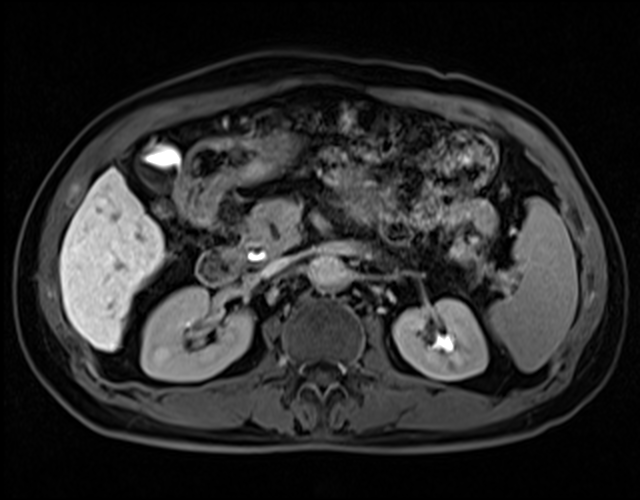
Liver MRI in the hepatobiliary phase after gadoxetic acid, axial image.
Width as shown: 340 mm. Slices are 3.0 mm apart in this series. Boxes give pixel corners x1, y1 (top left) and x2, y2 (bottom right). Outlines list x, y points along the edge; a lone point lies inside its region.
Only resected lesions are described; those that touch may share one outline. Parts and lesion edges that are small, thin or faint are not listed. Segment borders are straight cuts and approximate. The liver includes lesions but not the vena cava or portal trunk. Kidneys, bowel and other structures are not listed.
Liver: x1=60 y1=168 x2=163 y2=349. The spleen lies at x1=490 y1=200 x2=575 y2=369. The right paraspinal muscle group (erector spinae) lies at x1=162 y1=392 x2=315 y2=435. Left paraspinal muscle group (erector spinae): x1=328 y1=386 x2=487 y2=433.
No resected lesion lies on this slice.